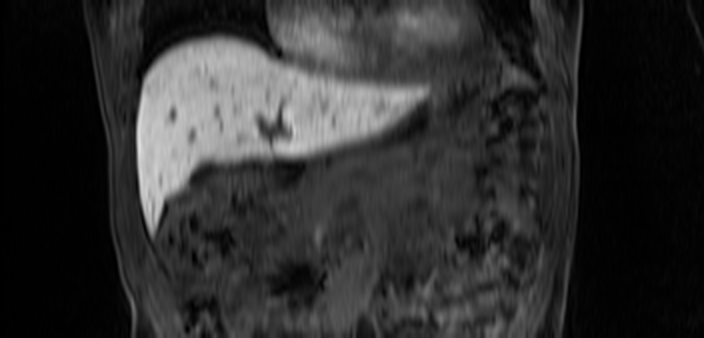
Hepatobiliary-phase MRI of the liver with Gd-EOB-DTPA, coronal reformat.
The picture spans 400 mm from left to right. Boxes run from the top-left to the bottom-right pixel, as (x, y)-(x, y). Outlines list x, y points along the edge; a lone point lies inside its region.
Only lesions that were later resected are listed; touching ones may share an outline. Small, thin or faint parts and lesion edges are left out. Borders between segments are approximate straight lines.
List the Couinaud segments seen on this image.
Segments II, III, IV, V and VIII.
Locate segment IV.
Outline (198, 37) (234, 37) (237, 42) (250, 42) (273, 63) (282, 63) (299, 74) (315, 75) (311, 104) (268, 152) (207, 157) (204, 163) (192, 157) (198, 138) (174, 122) (183, 121) (190, 109) (182, 101) (184, 85) (198, 77).
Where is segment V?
(136, 137)-(197, 231).
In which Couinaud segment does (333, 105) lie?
Segment II.